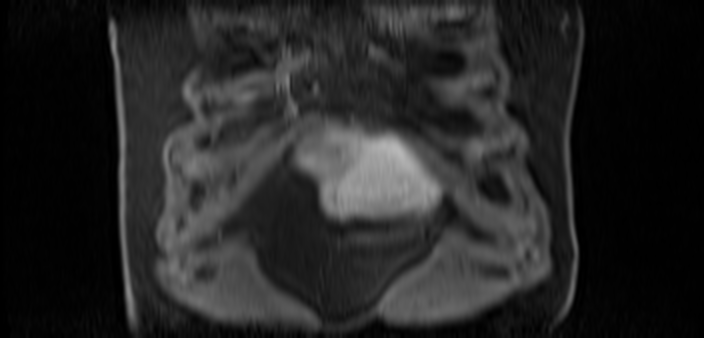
Gd-EOB-DTPA MRI, hepatobiliary phase, before liver resection, coronal reformatted image.
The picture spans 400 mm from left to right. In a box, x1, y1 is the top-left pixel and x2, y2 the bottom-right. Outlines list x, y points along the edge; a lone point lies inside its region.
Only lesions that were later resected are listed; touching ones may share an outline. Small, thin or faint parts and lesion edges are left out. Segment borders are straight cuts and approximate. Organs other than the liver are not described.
Findings:
- Segment III (left lateral section, inferior): outline 299,127 354,127 361,137 400,132 401,141 415,149 443,186 441,199 434,210 415,210 412,216 331,216 318,194 324,180 318,173 312,178 306,168 301,173 294,157 306,135